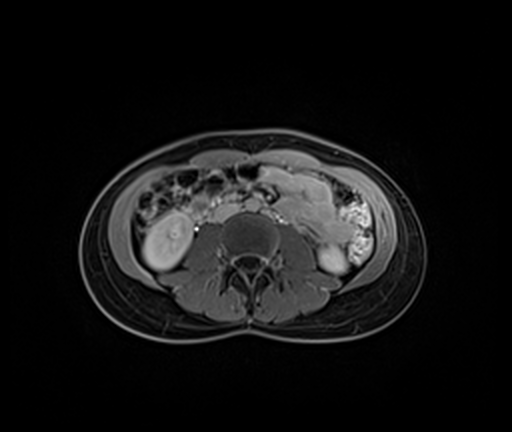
Hepatobiliary-phase MRI of the liver with Gd-EOB-DTPA, axial image.
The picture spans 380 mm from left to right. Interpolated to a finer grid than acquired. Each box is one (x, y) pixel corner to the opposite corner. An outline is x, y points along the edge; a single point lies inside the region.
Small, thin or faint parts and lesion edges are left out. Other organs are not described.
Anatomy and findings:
- Right back muscle group (paraspinal): outline 202,280 217,282 217,291 220,294 233,286 235,291 239,292 239,301 245,308 245,315 233,321 220,321 208,317 203,311 194,313 182,307 176,301 176,290
- Left back muscle group (paraspinal): outline 286,280 290,284 299,282 327,290 329,299 319,309 305,313 300,311 289,319 256,319 254,312 262,305 262,292 268,286 283,292